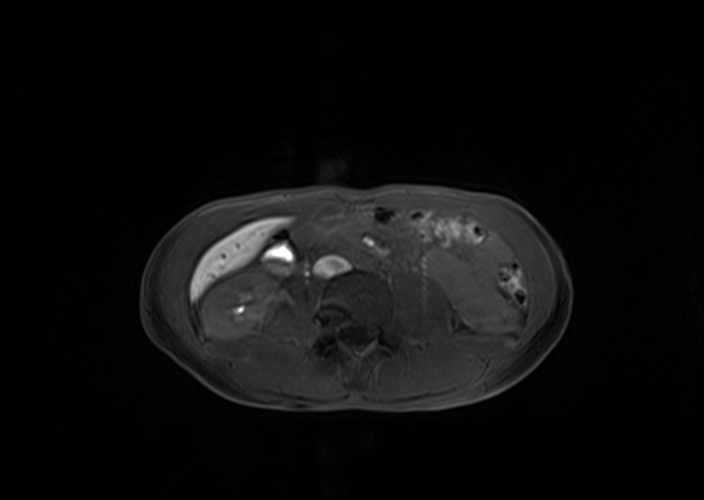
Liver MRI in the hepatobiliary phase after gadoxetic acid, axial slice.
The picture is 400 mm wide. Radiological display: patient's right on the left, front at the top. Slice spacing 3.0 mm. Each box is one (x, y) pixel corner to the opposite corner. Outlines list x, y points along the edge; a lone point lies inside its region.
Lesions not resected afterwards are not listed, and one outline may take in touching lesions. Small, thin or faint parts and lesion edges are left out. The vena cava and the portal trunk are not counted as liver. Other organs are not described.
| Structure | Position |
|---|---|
| liver | outline 274,218 291,218 293,221 276,229 259,255 229,273 218,275 195,301 190,299 190,280 196,264 216,242 248,224 |
| right paraspinal muscle group (erector spinae) | (280, 371) |
| left paraspinal muscle group (erector spinae) | (430, 370) |